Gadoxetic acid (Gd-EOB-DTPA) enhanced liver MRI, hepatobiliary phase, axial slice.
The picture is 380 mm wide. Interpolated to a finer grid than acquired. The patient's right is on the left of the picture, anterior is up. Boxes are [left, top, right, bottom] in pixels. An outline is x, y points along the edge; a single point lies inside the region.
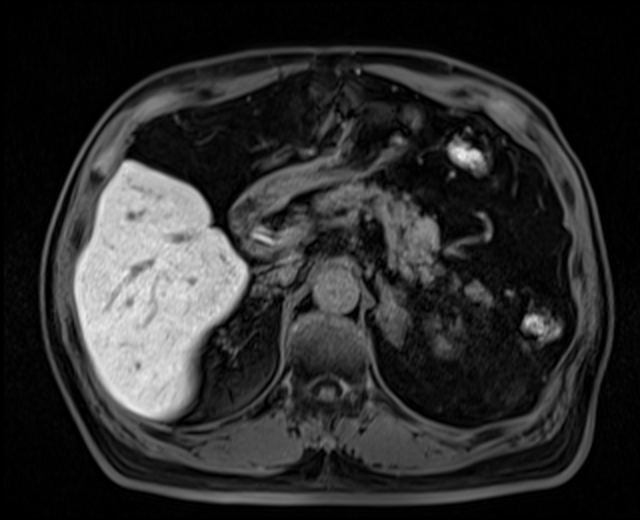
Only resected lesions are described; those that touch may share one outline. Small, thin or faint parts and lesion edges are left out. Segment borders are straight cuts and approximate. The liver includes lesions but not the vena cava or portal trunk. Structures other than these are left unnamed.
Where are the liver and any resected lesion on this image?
The liver lies at [74, 162, 249, 419].
This slice passes through no resected lesion.